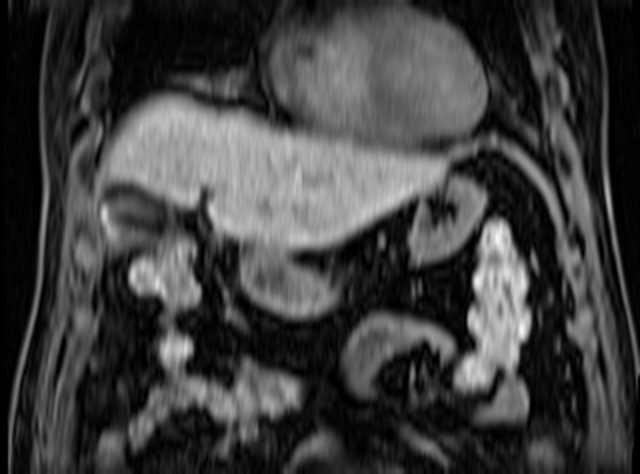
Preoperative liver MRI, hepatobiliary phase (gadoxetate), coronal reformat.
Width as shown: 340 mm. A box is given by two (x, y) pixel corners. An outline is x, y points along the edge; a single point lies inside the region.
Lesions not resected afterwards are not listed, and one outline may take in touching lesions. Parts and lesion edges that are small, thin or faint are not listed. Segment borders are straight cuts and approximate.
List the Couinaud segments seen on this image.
Segments II, III and IV.
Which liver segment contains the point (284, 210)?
Segment III (left lateral section, inferior).
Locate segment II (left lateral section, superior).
Outline (270, 132) (286, 132) (289, 138) (342, 138) (345, 145) (372, 145) (375, 151) (436, 151) (439, 158) (445, 159) (445, 170) (246, 170).
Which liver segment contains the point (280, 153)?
Segment II (left lateral section, superior).
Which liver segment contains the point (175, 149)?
Segment IV (left medial section).